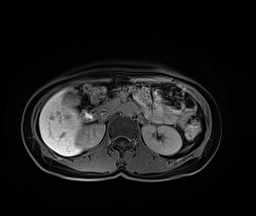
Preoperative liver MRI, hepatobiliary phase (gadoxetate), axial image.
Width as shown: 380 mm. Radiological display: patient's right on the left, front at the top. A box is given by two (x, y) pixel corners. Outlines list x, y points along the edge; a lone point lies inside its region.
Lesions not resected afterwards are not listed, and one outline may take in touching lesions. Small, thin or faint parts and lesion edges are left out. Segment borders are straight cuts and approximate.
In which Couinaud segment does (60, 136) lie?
S6.
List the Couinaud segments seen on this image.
S5 and S6.
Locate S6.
(40, 121)-(80, 155).